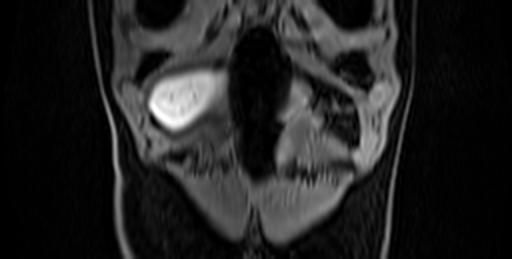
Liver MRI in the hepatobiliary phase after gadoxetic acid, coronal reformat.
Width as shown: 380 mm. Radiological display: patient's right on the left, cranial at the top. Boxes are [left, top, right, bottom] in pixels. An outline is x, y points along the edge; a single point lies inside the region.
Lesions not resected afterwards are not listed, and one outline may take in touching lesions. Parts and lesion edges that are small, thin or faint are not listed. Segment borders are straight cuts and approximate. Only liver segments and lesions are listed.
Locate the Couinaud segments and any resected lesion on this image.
Segment IV is seen at outline 187,73 222,73 223,87 217,99 203,112 187,120 185,124 168,124 166,81 184,77. Segment V: outline 152,101 165,101 165,104 167,106 165,110 167,124 164,120 160,120 160,118 156,116 152,108. Segment VIII: outline 165,81 165,91 167,94 165,100 152,100 156,90.
This slice passes through no resected lesion.